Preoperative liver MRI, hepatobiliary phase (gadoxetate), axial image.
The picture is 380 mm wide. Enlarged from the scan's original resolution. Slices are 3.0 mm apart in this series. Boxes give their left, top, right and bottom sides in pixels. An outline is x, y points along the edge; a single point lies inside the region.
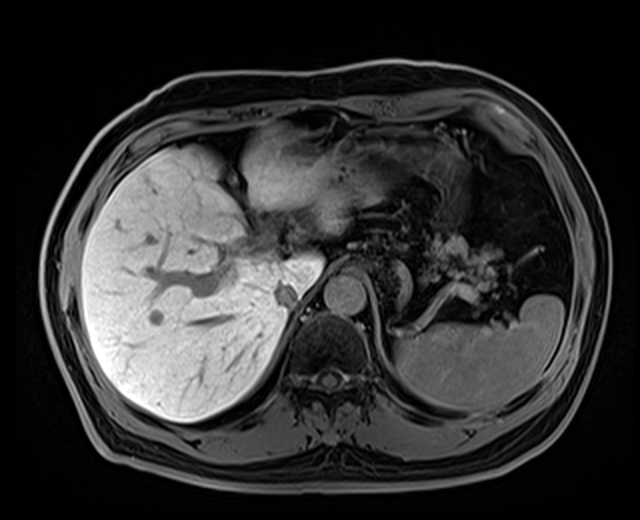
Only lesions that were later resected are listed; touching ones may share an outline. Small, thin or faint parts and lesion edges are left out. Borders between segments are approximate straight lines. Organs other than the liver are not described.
Segment 1 occupies left=264, top=254, right=323, bottom=297. Segment 3: left=244, top=142, right=343, bottom=233. Segment 4: outline (184, 148) (205, 154) (215, 164) (217, 185) (239, 208) (243, 235) (233, 247) (210, 245) (187, 229) (156, 215) (118, 187) (130, 172) (154, 154). Segment 7 occupies outline (272, 302) (279, 304) (287, 317) (267, 365) (237, 401) (195, 421) (166, 419) (126, 397) (106, 375) (94, 351). Segment 8 lies at outline (116, 188) (156, 216) (207, 242) (222, 256) (261, 270) (269, 283) (275, 286) (275, 301) (94, 349) (84, 317) (82, 260) (90, 232). The lesion lies at left=146, top=308, right=163, bottom=325, lying in segment 8, measuring 12 mm on this slice, hypointense relative to the liver.